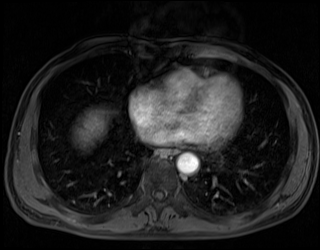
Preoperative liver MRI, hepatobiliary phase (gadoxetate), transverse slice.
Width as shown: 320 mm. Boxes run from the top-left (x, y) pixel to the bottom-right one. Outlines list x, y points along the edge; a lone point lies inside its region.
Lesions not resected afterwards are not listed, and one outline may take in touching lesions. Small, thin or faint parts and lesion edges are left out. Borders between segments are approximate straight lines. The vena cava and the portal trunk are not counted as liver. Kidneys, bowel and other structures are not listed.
Liver: (72, 110) to (106, 151).
No resected lesion lies on this slice.